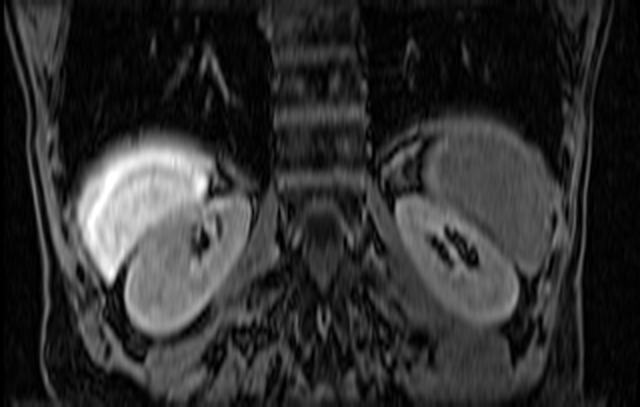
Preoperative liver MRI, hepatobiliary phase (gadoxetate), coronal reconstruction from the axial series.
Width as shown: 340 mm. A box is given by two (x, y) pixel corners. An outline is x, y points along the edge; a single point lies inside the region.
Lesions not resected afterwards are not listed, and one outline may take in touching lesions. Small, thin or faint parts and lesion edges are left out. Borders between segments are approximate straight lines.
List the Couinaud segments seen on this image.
Segments VI and VII.
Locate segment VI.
Outline (103, 169) (207, 170) (203, 202) (191, 202) (188, 208) (165, 214) (163, 219) (149, 225) (123, 255) (112, 282) (106, 281) (104, 272) (96, 264) (82, 221) (76, 219) (78, 199) (88, 176).
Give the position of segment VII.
Outline (137, 136) (144, 136) (147, 141) (168, 141) (171, 147) (186, 147) (189, 153) (200, 153) (207, 159) (207, 169) (105, 169) (105, 164) (114, 162) (114, 154) (121, 147) (134, 145).
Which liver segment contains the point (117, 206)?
Segment VI.